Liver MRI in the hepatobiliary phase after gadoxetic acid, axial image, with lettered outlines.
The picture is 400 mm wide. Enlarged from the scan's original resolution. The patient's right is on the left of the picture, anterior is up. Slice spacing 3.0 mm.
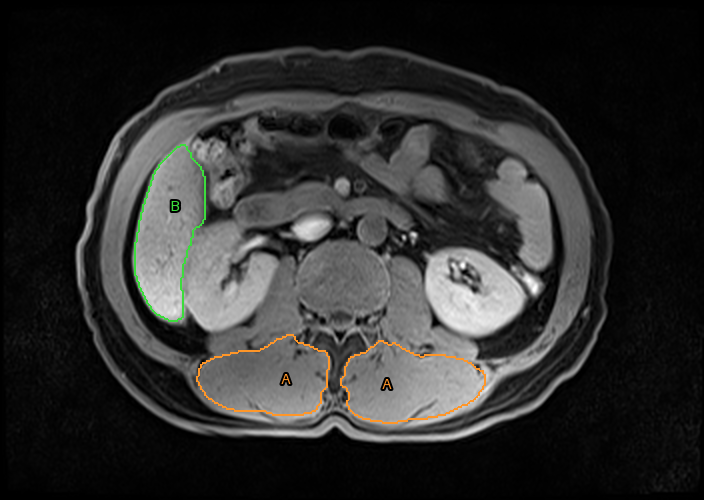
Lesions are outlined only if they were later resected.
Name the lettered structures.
A: paraspinal muscle group
B: liver